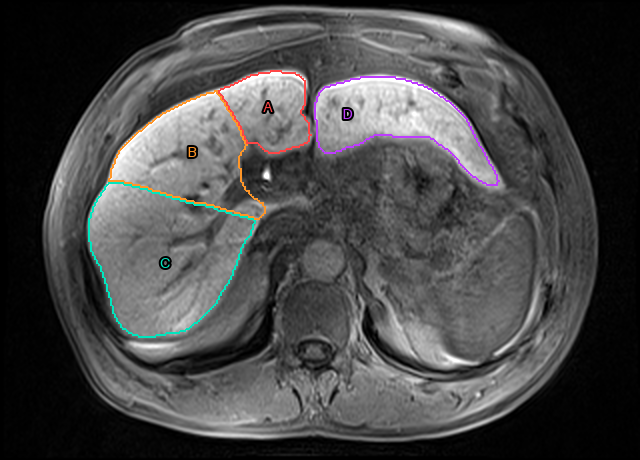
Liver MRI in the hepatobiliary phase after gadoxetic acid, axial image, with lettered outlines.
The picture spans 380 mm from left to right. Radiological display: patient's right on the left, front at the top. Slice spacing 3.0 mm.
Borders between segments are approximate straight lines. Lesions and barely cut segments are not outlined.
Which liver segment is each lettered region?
A: segment IV
B: segment V
C: segment VI
D: segment III